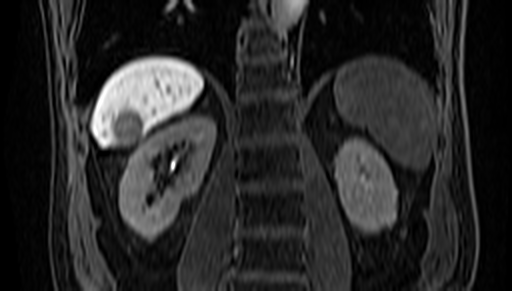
Hepatobiliary-phase MRI of the liver with Gd-EOB-DTPA, coronal reformat.
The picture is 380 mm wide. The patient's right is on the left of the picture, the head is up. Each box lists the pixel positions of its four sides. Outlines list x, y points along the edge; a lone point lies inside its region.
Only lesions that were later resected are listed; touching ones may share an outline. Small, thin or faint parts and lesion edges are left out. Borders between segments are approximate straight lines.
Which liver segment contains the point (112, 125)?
Segment VI (right posterior section, inferior).
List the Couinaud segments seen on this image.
Segments VI and VII.
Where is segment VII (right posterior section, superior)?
Outline (142, 57) (173, 57) (175, 61) (185, 61) (187, 65) (191, 65) (203, 82) (191, 103) (98, 104) (98, 98) (112, 73) (116, 73) (124, 65) (130, 65) (132, 61) (140, 61).
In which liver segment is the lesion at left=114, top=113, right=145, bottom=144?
Segment VI.
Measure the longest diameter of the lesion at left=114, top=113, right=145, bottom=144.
About 27 mm.
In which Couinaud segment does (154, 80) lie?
Segment VII (right posterior section, superior).
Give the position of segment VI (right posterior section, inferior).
Outline (97, 105) (189, 105) (189, 107) (184, 112) (177, 112) (169, 120) (163, 120) (161, 124) (153, 124) (147, 130) (147, 136) (143, 140) (135, 140) (133, 144) (113, 144) (110, 149) (105, 149) (96, 140) (92, 132) (92, 118).